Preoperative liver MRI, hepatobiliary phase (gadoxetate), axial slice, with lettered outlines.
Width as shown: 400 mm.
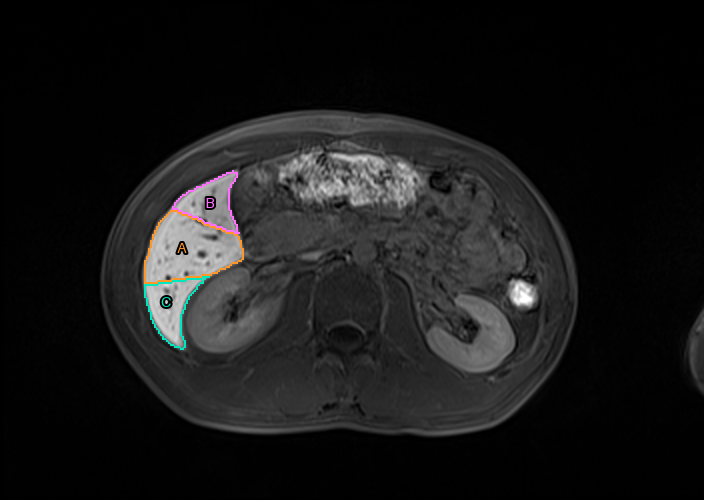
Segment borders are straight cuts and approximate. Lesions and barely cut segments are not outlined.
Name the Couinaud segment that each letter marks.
A: segment V
B: segment IV
C: segment VI